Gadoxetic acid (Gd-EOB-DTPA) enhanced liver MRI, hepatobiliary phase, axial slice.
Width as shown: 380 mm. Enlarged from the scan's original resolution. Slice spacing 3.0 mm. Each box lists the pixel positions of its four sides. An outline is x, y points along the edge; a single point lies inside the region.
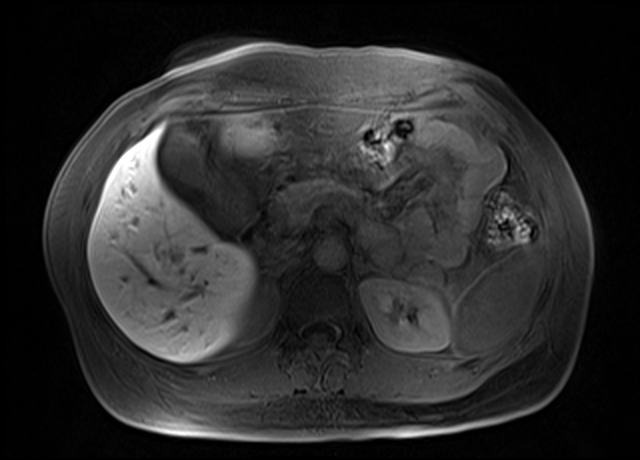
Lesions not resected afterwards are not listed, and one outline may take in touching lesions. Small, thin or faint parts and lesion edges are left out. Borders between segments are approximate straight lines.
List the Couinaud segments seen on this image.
Segments 5 and 6.
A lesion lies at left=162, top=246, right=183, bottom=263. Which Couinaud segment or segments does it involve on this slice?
Segment 5.
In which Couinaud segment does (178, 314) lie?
Segment 6.
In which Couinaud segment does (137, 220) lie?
Segment 5.